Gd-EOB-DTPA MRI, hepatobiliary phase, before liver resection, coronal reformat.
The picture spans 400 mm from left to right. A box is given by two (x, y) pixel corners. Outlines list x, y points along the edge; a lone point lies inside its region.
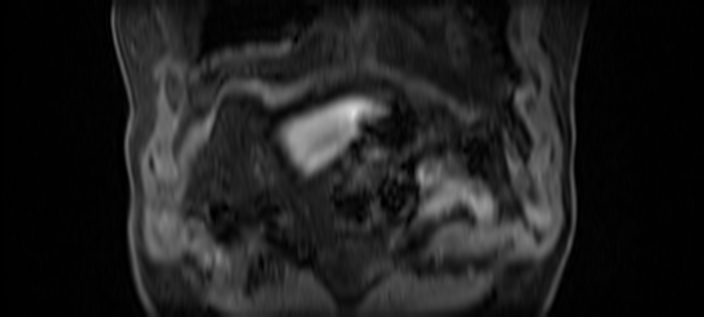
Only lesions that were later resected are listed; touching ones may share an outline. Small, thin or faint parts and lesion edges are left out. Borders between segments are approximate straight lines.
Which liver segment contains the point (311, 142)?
Segment III (left lateral section, inferior).
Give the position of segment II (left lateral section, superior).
Outline (339, 100) (368, 100) (369, 104) (373, 107) (373, 109) (372, 110) (326, 110) (327, 106) (336, 106) (338, 104).
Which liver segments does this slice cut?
Segments II and III.
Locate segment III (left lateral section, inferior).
Outline (313, 111) (367, 111) (367, 114) (355, 117) (351, 135) (324, 163) (319, 163) (316, 168) (301, 168) (290, 157) (284, 133) (290, 122) (302, 122).